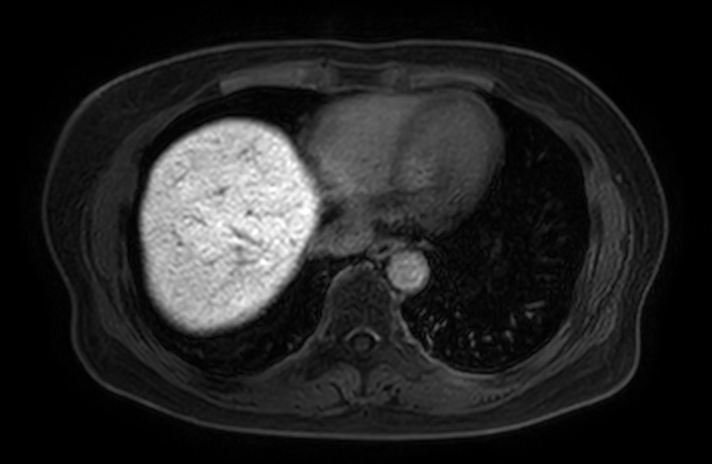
Gadoxetic acid (Gd-EOB-DTPA) enhanced liver MRI, hepatobiliary phase, axial slice.
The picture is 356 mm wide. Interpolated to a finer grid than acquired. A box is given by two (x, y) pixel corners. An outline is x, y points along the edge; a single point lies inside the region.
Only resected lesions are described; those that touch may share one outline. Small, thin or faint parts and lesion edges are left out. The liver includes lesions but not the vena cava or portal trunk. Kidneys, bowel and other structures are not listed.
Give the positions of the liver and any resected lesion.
The liver occupies (142, 120)-(315, 329).
This slice passes through no resected lesion.